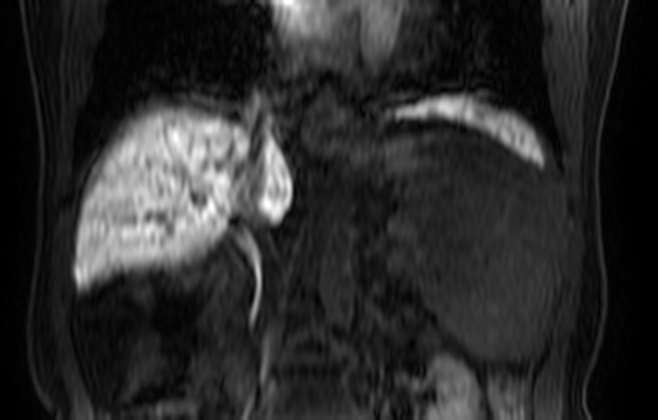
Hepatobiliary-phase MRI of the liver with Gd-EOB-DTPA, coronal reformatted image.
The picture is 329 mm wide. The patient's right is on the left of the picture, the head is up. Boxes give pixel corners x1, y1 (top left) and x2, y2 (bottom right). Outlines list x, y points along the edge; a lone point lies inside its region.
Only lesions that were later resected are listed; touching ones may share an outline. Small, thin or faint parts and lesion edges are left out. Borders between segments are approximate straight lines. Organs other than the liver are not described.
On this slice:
- Segment 1: outline 260,132 279,133 295,189 276,223 261,223 266,217 254,214 258,209 250,205 262,204 262,195 240,195 240,187 228,186 240,176 239,184 255,185 248,192 260,190
- Segment 2: outline 425,96 490,96 489,104 522,116 537,133 545,166 527,163 496,135 481,131 480,123 465,123 462,115 384,118 400,110 387,100
- Segment 5: x1=72 y1=184 x2=235 y2=291
- Segment 7: outline 232,108 248,108 251,112 258,112 261,116 271,117 263,125 269,131 260,131 254,123 247,125 249,130 241,134 249,137 247,145 249,150 236,163 232,163
- Segment 8: x1=88 y1=100 x2=231 y2=183
No lesion that was later resected is cut by this slice.